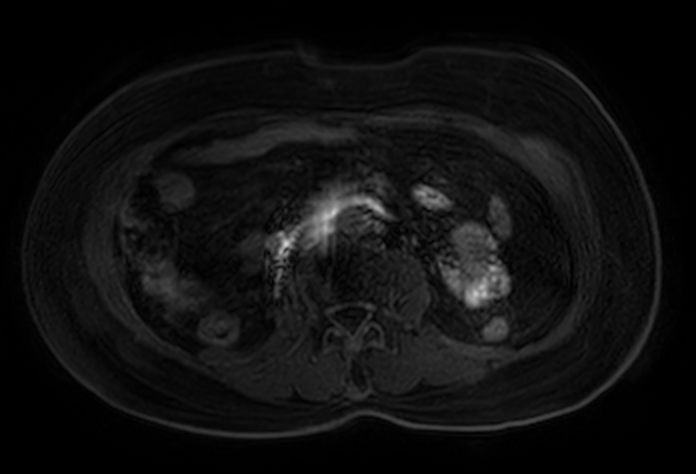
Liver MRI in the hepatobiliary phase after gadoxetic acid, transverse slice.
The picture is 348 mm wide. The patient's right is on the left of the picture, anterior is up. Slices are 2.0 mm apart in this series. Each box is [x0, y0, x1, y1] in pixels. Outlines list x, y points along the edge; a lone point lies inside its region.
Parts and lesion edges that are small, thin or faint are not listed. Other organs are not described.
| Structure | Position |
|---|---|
| right paraspinal muscle group (erector spinae) | outline 298,334 311,336 312,352 323,352 328,344 339,352 343,381 327,399 302,397 295,385 291,386 289,397 268,397 232,379 234,372 |
| left paraspinal muscle group (erector spinae) | outline 404,334 431,334 483,369 473,379 447,387 426,387 424,376 420,375 405,393 386,391 372,371 370,356 374,350 381,352 386,348 399,354 |